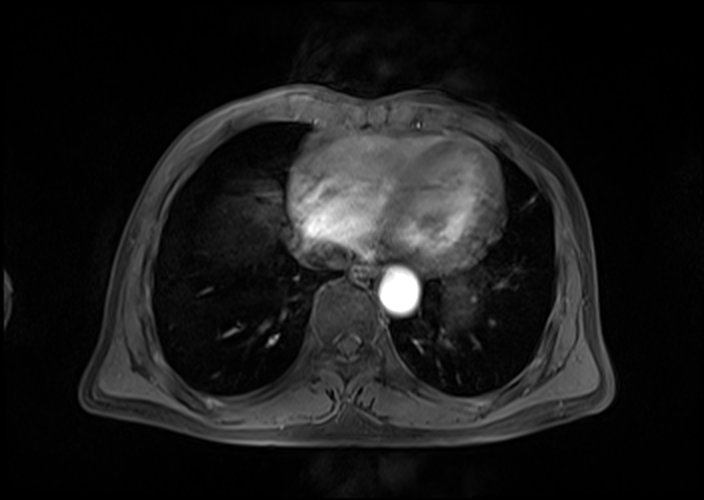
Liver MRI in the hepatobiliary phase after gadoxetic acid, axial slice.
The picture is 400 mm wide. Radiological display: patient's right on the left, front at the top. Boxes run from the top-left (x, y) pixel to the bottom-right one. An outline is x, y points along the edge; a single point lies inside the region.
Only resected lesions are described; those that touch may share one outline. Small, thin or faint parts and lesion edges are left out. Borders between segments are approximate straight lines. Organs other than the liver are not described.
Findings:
- S8: (262, 207)
This slice passes through no resected lesion.